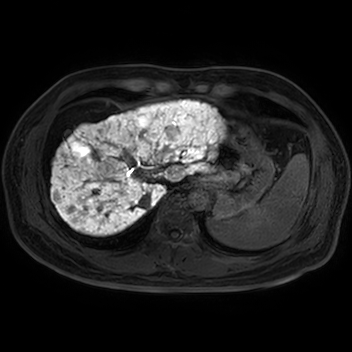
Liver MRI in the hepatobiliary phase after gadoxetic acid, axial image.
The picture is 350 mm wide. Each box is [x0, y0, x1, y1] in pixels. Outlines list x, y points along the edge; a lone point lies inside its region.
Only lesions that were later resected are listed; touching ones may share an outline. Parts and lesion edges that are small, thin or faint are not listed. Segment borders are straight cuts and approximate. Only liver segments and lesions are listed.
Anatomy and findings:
- Segment 1: [142, 183, 165, 204]
- Segment 2: [117, 100, 223, 180]
- Segment 4: outline 114,115 116,115 129,148 134,156 129,155 125,160 125,178 115,176 89,163 87,161 95,160 98,157 98,151 89,142 83,140 77,133 81,125 95,124
- Segment 7: outline 140,191 143,193 134,205 141,209 143,212 120,230 106,234 93,234 78,230 67,222
- Segment 8: outline 61,143 66,146 78,159 115,177 129,181 141,187 141,190 66,221 51,198 53,162
No resected lesion lies on this slice.